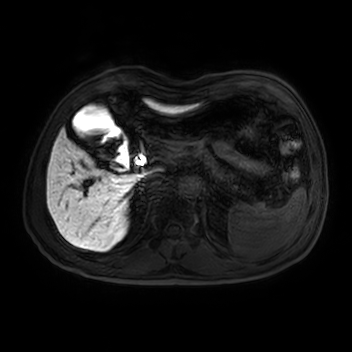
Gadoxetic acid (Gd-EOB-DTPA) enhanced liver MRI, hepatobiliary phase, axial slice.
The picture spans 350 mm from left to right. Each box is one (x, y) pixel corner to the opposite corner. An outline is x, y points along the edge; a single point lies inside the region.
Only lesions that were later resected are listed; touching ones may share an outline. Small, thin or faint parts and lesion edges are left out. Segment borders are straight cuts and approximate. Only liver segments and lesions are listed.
Couinaud segment III occupies outline 146,99 152,100 159,104 165,105 166,106 194,105 194,106 192,108 188,109 185,111 183,111 182,112 179,112 178,113 167,113 166,112 159,111 156,109 152,108 145,101. Couinaud segment V: outline 62,130 69,141 114,172 123,175 145,174 132,183 128,182 89,192 84,190 82,193 47,200 48,167 54,146. Couinaud segment VI occupies outline 128,183 132,185 132,189 127,198 127,211 125,214 127,222 126,231 108,249 101,251 75,245 59,231 49,210 47,201 79,194 87,196 90,192 109,189.
This slice passes through no resected lesion.